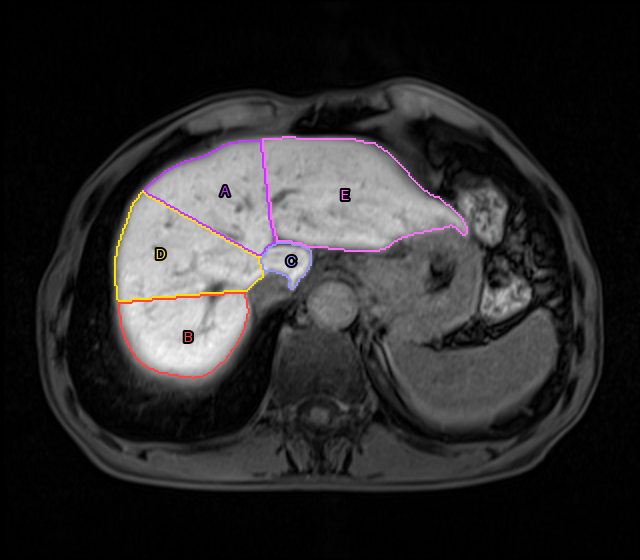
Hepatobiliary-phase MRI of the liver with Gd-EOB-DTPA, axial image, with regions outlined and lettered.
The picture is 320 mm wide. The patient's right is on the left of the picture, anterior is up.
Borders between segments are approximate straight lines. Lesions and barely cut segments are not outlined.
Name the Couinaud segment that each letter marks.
A: segment IV (left medial section)
B: segment VII (right posterior section, superior)
C: segment I (caudate lobe)
D: segment VIII (right anterior section, superior)
E: segment II (left lateral section, superior)